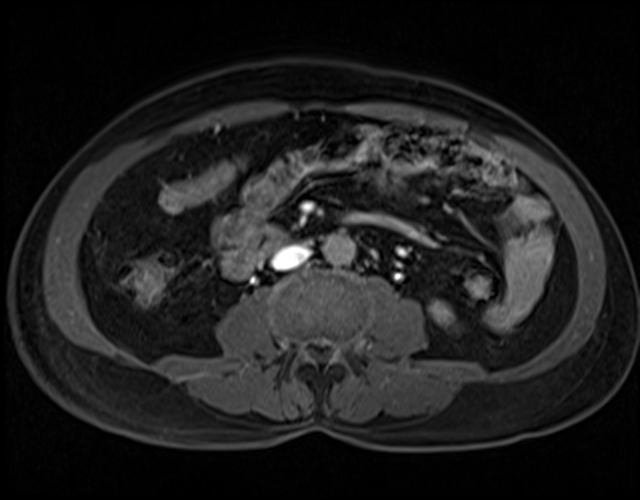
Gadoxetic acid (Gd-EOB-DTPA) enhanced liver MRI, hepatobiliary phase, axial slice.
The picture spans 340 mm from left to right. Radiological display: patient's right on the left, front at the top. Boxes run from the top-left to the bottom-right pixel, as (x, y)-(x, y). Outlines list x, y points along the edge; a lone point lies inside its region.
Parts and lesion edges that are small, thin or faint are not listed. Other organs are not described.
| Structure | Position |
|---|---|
| right back muscle group (paraspinal) | (190, 364)-(311, 419) |
| left back muscle group (paraspinal) | (332, 360)-(451, 421) |